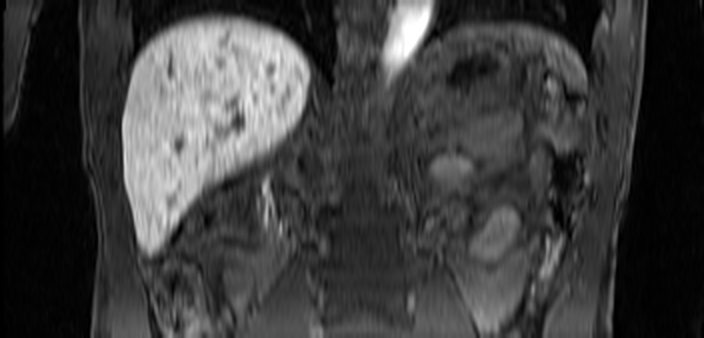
Liver MRI in the hepatobiliary phase after gadoxetic acid, coronal reformat.
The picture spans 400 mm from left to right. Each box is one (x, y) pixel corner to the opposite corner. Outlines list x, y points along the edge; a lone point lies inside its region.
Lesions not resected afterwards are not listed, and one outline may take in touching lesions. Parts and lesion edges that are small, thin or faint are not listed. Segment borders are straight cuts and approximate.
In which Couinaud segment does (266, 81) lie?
Segment VII.
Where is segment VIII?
Outline 169,26 182,26 191,38 193,48 231,61 217,62 214,68 201,68 198,73 173,73 170,78 155,78 154,94 128,94 138,54 148,46 151,37 166,32 and outline 289,116 299,117 294,131 244,131 245,127 270,127 273,121 287,121.
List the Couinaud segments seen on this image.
Segments V, VI, VII and VIII.
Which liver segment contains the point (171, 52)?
Segment VIII.
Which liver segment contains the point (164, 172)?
Segment VI.
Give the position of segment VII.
Outline 179,21 256,21 258,26 282,32 311,64 303,114 273,120 270,126 245,126 243,131 122,131 127,95 154,95 155,79 198,74 201,69 232,61 193,47.